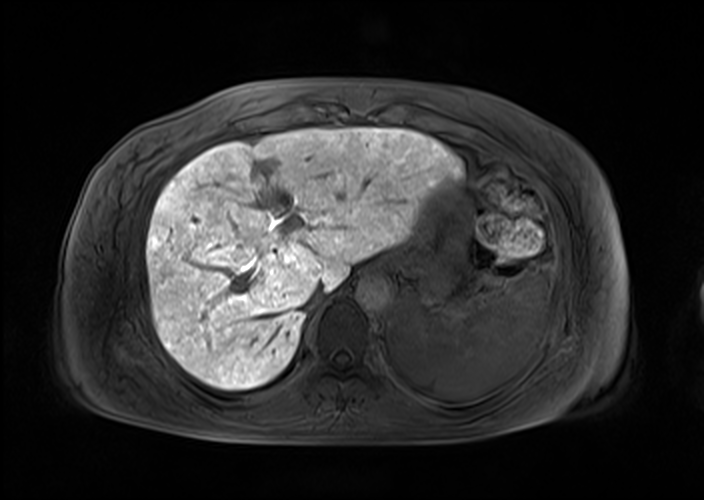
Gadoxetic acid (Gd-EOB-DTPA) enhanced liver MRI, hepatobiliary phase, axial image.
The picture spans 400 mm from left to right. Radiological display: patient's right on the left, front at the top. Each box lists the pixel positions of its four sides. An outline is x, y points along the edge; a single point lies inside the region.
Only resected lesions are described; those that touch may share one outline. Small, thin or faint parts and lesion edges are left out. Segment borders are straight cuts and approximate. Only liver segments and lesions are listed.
{"segment I": "outline (324, 254) (337, 256) (351, 264) (349, 275) (329, 293) (324, 291) (322, 285) (322, 260)", "segment II": "outline (296, 128) (411, 128) (443, 142) (463, 162) (463, 179) (459, 183) (453, 179) (448, 181) (427, 200) (405, 243) (350, 263) (322, 251) (284, 135) (286, 130)", "segment IV": "outline (268, 134) (285, 136) (323, 252) (321, 273) (292, 263) (158, 199) (162, 186) (200, 152) (224, 142) (253, 146)", "segment VII": "outline (296, 310) (305, 314) (305, 321) (291, 361) (275, 377) (255, 387) (222, 389) (202, 383) (170, 355) (160, 339)", "segment VIII": "outline (156, 200) (292, 264) (317, 272) (321, 276) (319, 287) (311, 299) (295, 311) (160, 337) (150, 319) (146, 271) (146, 232)"}
No lesion that was later resected is cut by this slice.